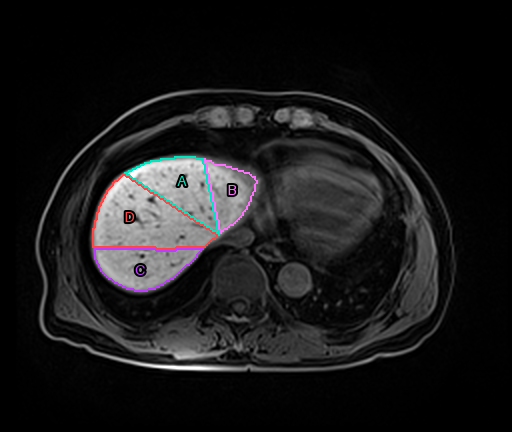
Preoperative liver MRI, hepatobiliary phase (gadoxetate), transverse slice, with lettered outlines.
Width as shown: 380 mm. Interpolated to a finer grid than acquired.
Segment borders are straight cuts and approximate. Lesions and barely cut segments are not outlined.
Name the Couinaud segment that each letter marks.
A: segment IV (left medial section)
B: segment II (left lateral section, superior)
C: segment VII (right posterior section, superior)
D: segment VIII (right anterior section, superior)